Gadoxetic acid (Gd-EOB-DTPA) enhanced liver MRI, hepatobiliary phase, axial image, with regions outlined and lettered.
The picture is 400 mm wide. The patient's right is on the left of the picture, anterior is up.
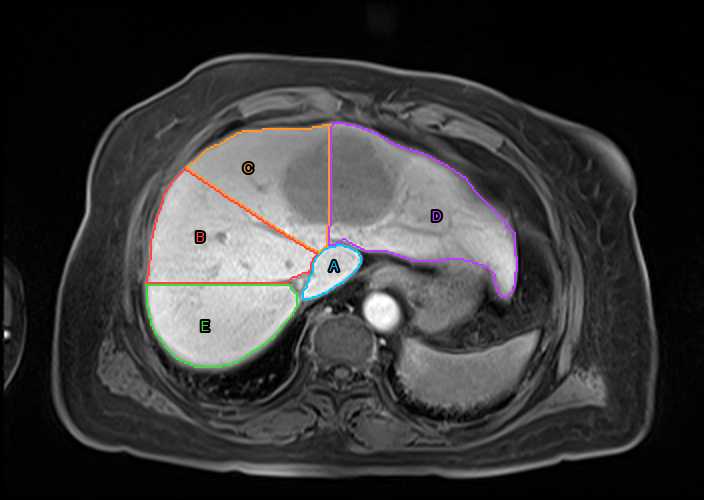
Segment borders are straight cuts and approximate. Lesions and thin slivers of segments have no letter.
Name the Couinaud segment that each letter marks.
A: segment 1
B: segment 8
C: segment 4
D: segment 2
E: segment 7